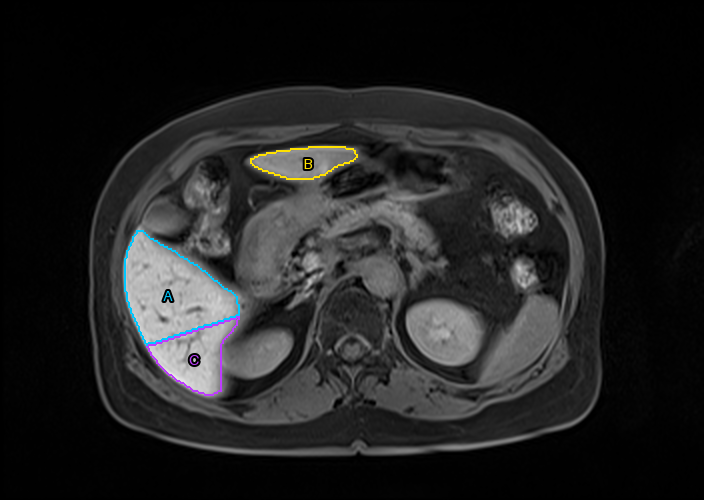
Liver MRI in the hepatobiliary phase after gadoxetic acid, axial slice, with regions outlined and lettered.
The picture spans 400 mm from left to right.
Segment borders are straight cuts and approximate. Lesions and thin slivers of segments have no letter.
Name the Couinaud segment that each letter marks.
A: segment 5
B: segment 3
C: segment 6